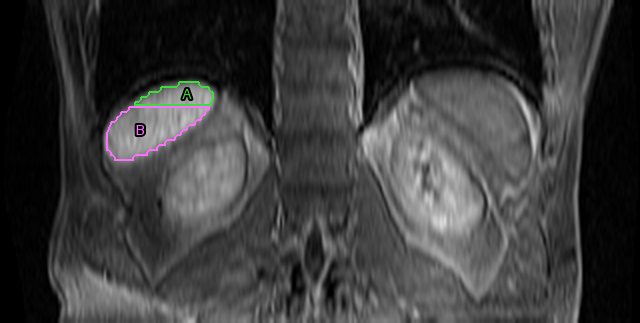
Gadoxetic acid (Gd-EOB-DTPA) enhanced liver MRI, hepatobiliary phase, coronal reformat, with regions outlined and lettered.
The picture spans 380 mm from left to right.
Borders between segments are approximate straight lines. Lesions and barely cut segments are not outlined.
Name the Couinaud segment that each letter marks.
A: segment VII
B: segment VI